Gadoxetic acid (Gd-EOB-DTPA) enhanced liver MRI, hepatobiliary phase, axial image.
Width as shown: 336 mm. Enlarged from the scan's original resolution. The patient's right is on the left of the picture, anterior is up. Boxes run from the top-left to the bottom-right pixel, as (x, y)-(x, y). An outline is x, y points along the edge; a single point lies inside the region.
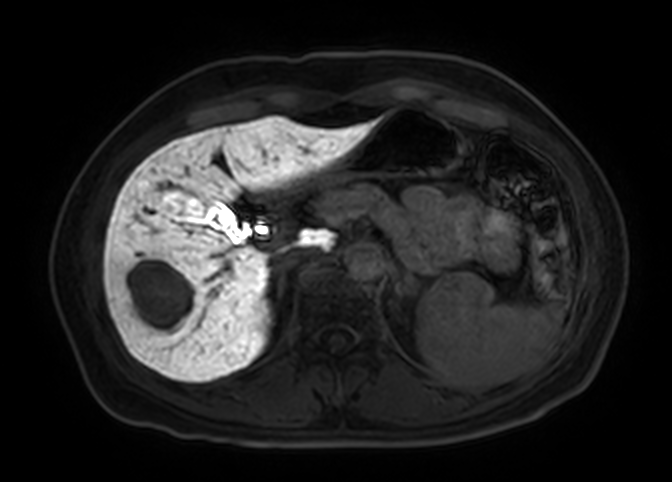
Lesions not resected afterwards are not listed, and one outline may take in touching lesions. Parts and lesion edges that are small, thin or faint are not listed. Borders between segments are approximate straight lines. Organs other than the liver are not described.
Segment I (caudate lobe) occupies outline (306, 228) (323, 228) (324, 230) (329, 230) (333, 234) (333, 243) (331, 247) (324, 249) (323, 247) (316, 247) (315, 245) (302, 245) (300, 243) (300, 232). Segment III (left lateral section, inferior) occupies outline (268, 116) (281, 116) (302, 126) (326, 130) (358, 124) (371, 127) (351, 149) (317, 169) (277, 185) (248, 187) (236, 181) (228, 165) (222, 151) (222, 128). Segment IV (left medial section) lies at outline (214, 128) (221, 128) (221, 149) (211, 156) (211, 163) (239, 186) (235, 197) (202, 197) (171, 179) (160, 179) (152, 187) (130, 177) (136, 166) (168, 144). Segment V (right anterior section, inferior): outline (128, 178) (151, 186) (149, 191) (175, 210) (180, 224) (213, 236) (226, 254) (255, 252) (263, 256) (265, 267) (106, 297) (106, 236). Segment VI (right posterior section, inferior): outline (256, 268) (265, 268) (261, 294) (267, 312) (265, 339) (257, 355) (243, 367) (205, 381) (176, 379) (140, 361) (116, 333) (106, 298). Lesion: outline (142, 258) (167, 260) (195, 288) (195, 309) (177, 331) (148, 325) (136, 315) (128, 299) (124, 274), lying in segment VI, partly also segment V, longest diameter 41 mm here, darker than the surrounding parenchyma.